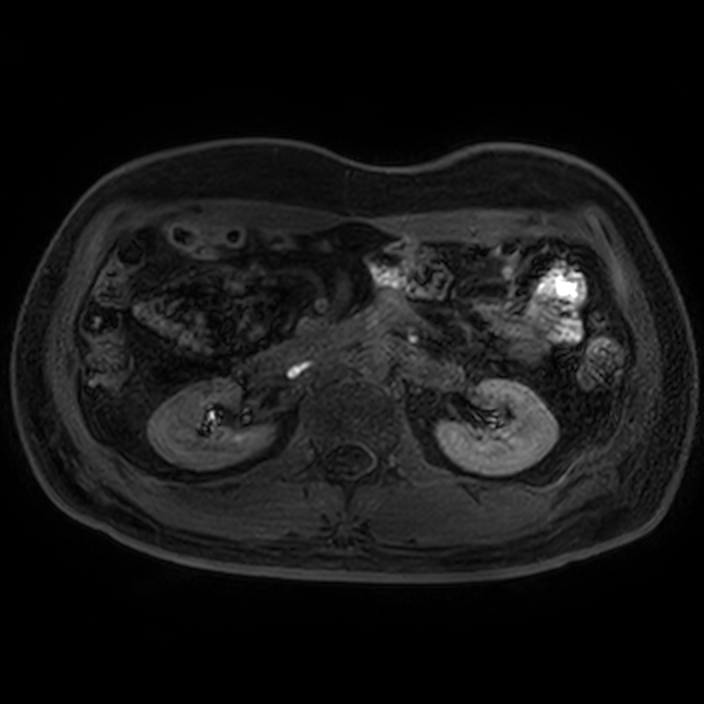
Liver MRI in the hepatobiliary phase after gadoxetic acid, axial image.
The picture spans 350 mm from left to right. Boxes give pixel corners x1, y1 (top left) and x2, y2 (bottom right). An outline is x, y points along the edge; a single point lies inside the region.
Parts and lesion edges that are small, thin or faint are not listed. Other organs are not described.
The right paraspinal musculature occupies x1=154 y1=480 x2=345 y2=537. Left paraspinal musculature: x1=354 y1=482 x2=543 y2=543.